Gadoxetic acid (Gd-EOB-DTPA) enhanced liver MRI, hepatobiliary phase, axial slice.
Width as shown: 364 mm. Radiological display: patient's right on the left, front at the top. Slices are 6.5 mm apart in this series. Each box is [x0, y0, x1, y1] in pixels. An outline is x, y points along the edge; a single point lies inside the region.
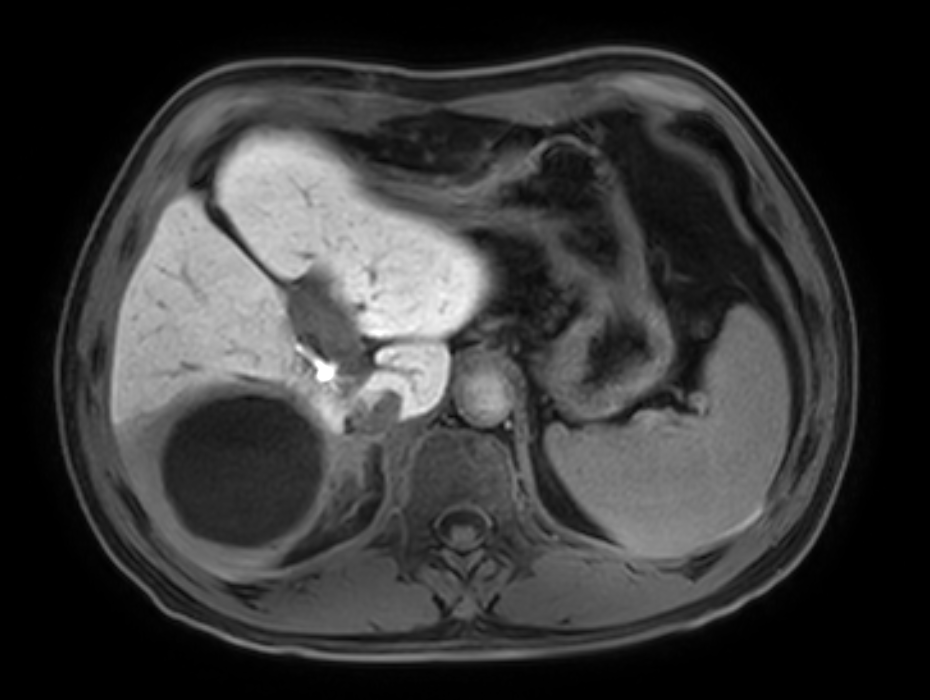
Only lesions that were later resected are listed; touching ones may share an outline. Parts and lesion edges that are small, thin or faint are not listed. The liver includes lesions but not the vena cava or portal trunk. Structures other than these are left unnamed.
The liver occupies box [111, 197, 350, 578] and outline 260,129 306,134 338,156 374,202 448,230 480,253 485,270 480,313 463,329 426,338 440,342 449,356 441,402 403,420 397,417 401,399 389,387 371,397 368,409 356,402 374,372 376,352 405,339 372,339 346,316 319,275 276,279 244,246 215,183 224,157. The spleen lies at outline 740,304 766,323 789,377 791,424 780,463 738,522 670,552 628,549 565,489 553,468 547,431 558,424 566,432 630,428 650,436 692,428 709,411 709,358 717,349 729,310. The focal liver lesion is seen at [160, 391, 326, 550], 67 mm across on this slice, darker than the surrounding parenchyma.